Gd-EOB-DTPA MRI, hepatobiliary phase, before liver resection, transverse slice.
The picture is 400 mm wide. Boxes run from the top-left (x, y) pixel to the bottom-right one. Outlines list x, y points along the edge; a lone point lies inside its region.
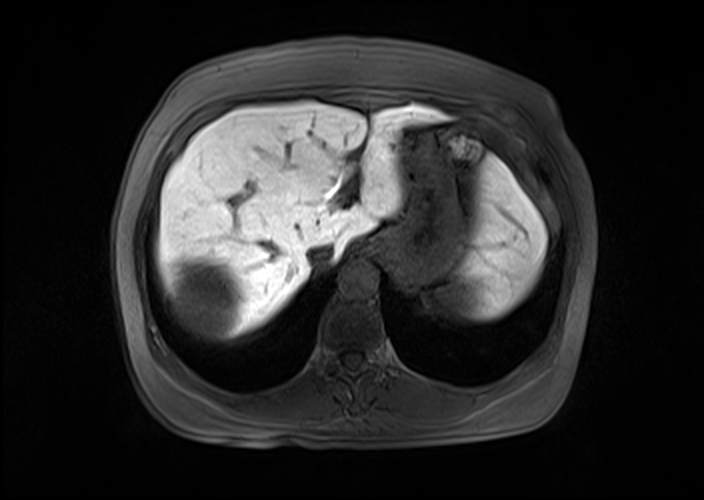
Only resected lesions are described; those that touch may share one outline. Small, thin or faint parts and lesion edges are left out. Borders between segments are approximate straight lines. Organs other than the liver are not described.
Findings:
- Segment I: (346, 224)
- Segment III: (383, 174) and (507, 251)
- Segment IV: (313, 142)
- Segment VII: (217, 284)
- Segment VIII: (229, 176)
- Liver lesion: (170, 258) to (239, 339); located in segment VII; measuring 51 mm on this slice; hypointense relative to the liver